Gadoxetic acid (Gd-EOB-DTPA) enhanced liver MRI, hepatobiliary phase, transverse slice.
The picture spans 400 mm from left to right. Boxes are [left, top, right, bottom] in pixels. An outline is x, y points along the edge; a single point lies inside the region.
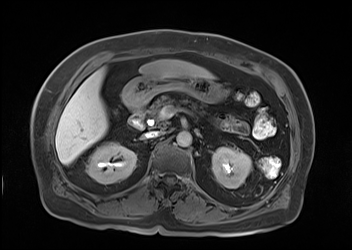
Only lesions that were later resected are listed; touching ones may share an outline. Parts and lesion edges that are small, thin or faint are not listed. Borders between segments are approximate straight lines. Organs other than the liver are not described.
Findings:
- Segment III: outline 163,59 176,59 180,61 189,62 196,66 206,69 213,74 217,79 207,79 201,77 194,77 190,75 158,77 154,75 146,74 143,72 139,72 139,69 142,66
- Segment V: outline 105,66 106,67 106,75 99,87 99,98 107,117 107,129 57,130 61,116 76,91 97,70
- Segment VI: outline 57,131 106,131 106,132 94,143 78,154 68,164 63,164 59,159 56,149